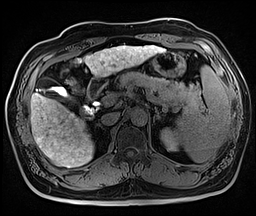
Hepatobiliary-phase MRI of the liver with Gd-EOB-DTPA, axial slice.
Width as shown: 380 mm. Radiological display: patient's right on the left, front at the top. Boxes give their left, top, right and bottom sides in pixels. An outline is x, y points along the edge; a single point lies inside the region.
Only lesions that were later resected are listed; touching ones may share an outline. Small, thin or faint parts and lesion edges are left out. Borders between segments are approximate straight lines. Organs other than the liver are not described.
S3 occupies left=85, top=45, right=164, bottom=76. S5 occupies left=31, top=93, right=84, bottom=135. S6 lies at left=34, top=128, right=93, bottom=167.
No resected lesion lies on this slice.